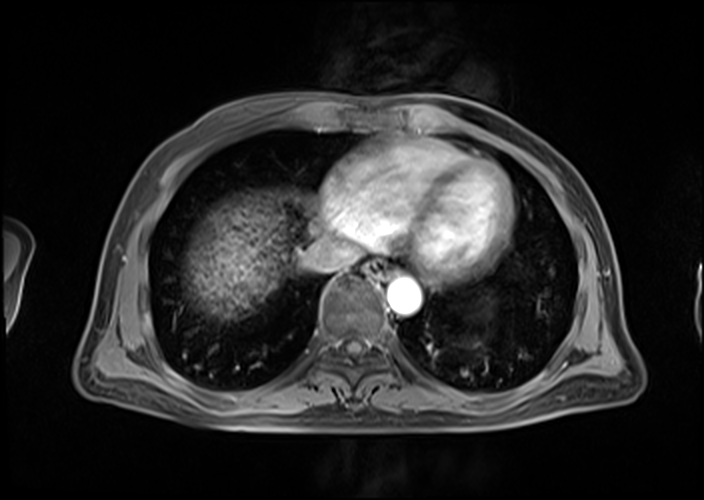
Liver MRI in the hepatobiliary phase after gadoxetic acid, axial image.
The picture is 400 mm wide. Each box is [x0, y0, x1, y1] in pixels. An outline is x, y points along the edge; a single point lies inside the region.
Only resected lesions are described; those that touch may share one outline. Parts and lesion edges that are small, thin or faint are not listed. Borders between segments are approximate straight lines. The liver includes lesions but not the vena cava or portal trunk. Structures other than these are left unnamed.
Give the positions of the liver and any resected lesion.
The liver lies at outline 236,204 259,204 273,216 275,257 257,291 231,307 212,307 186,287 188,252 204,222 216,212.